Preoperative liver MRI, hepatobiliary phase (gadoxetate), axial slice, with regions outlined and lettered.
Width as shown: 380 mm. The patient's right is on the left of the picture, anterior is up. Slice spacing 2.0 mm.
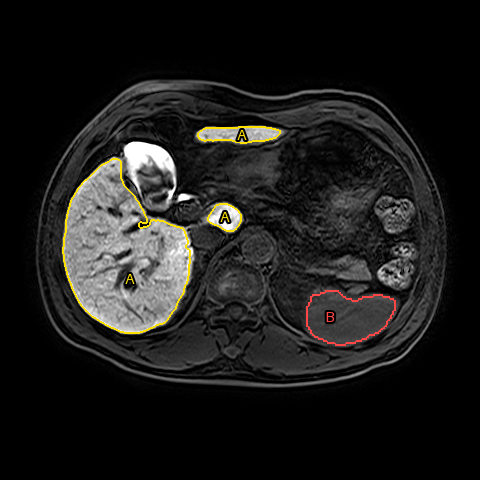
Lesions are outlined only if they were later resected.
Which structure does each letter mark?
A: liver
B: spleen